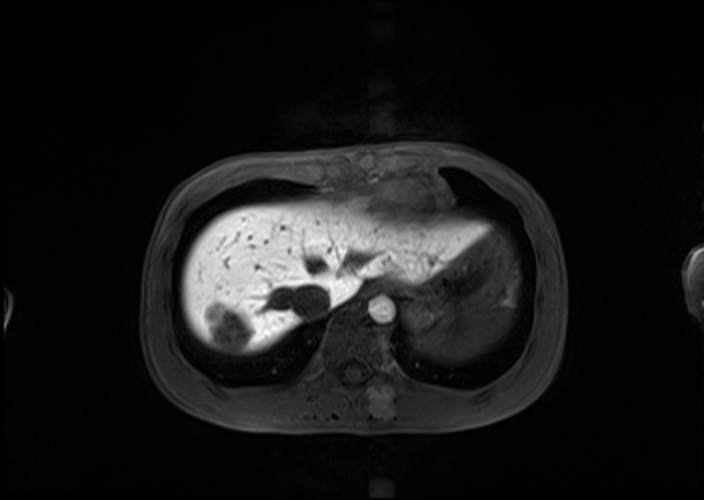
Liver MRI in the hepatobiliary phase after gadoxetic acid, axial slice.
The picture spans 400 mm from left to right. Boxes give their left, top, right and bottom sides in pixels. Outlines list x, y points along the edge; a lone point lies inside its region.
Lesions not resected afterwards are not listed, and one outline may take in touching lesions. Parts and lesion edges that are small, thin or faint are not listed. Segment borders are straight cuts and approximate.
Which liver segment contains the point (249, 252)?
S8.
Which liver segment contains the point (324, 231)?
S4.
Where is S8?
Outline (250, 204) (279, 206) (321, 285) (306, 285) (293, 294) (293, 299) (186, 295) (184, 268) (192, 244) (218, 216).
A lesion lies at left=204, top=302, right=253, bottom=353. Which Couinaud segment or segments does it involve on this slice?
S7.
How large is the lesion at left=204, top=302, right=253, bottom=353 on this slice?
About 33 mm.
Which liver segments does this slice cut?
S1, S2, S4, S7 and S8.
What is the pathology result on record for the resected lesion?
Teratoma.